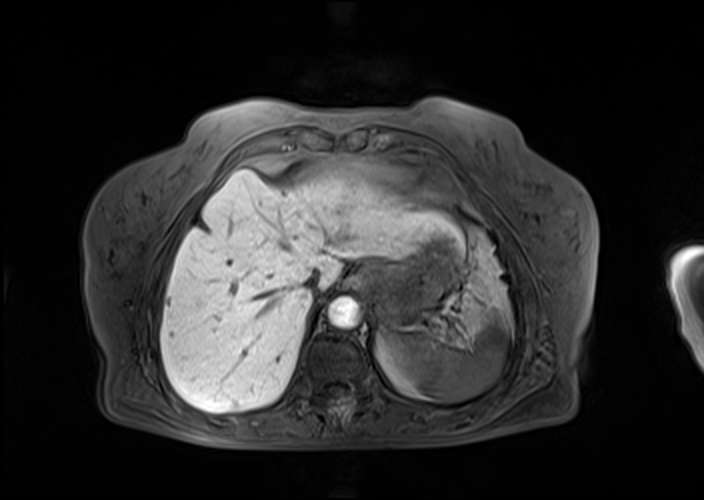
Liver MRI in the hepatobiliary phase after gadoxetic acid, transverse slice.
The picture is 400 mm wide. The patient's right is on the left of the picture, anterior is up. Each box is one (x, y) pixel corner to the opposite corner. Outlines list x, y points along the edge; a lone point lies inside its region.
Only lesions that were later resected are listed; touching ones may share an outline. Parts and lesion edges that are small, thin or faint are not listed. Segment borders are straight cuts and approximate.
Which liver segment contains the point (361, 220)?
Segment II.
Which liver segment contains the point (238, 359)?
Segment VII.
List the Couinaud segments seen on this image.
Segments I, II, IV, VII and VIII.
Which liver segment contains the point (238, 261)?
Segment VIII.